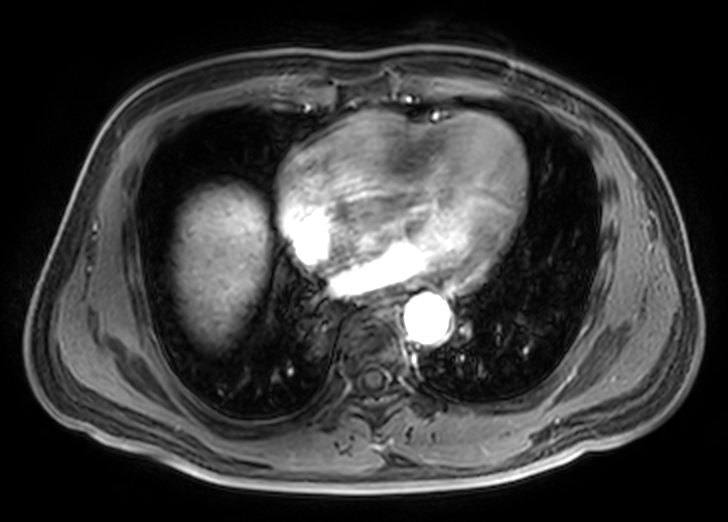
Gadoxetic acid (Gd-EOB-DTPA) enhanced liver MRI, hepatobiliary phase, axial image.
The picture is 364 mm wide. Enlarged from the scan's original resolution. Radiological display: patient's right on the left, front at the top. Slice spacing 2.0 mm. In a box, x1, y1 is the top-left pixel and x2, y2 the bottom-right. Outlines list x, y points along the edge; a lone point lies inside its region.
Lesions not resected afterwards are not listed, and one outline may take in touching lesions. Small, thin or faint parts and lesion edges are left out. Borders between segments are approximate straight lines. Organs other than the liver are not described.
Segment VII (right posterior section, superior) lies at (215, 300). Segment VIII (right anterior section, superior): (221, 229).
No lesion that was later resected is cut by this slice.